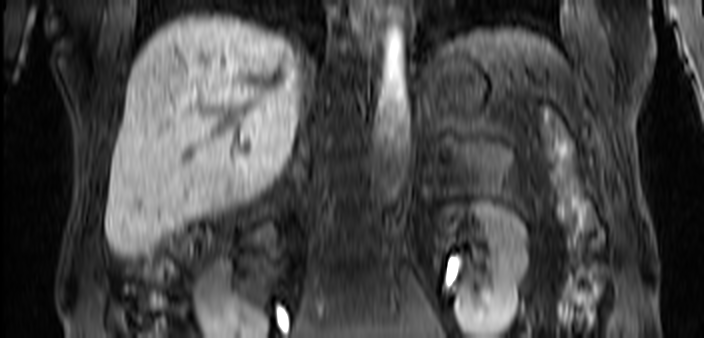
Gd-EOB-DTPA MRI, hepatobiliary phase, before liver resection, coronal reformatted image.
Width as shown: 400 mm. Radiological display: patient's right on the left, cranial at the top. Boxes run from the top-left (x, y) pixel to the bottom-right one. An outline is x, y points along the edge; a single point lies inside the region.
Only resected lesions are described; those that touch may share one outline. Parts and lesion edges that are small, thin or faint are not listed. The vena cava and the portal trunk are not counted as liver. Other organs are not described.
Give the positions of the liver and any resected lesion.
Liver: outline 183,16 232,16 283,38 291,48 299,85 293,141 275,178 248,200 188,216 172,231 163,231 143,252 116,252 106,230 106,212 130,75 156,33.